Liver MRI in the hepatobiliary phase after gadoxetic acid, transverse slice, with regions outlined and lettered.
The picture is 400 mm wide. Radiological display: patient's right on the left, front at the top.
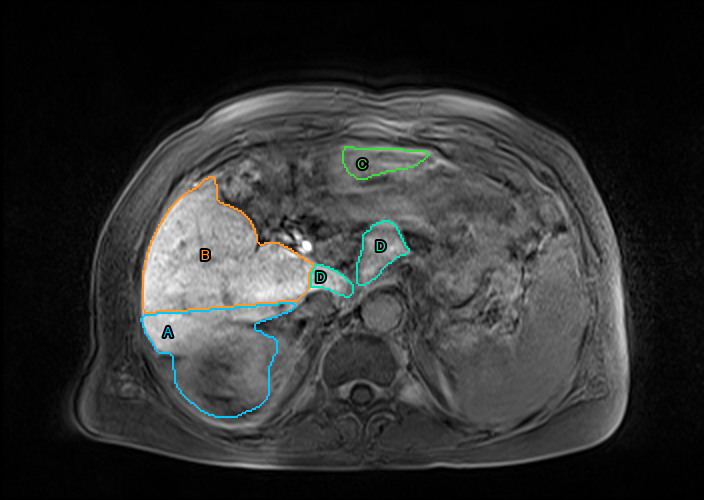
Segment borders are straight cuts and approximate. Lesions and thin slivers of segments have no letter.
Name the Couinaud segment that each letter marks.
A: segment VI (right posterior section, inferior)
B: segment V (right anterior section, inferior)
C: segment III (left lateral section, inferior)
D: segment I (caudate lobe)